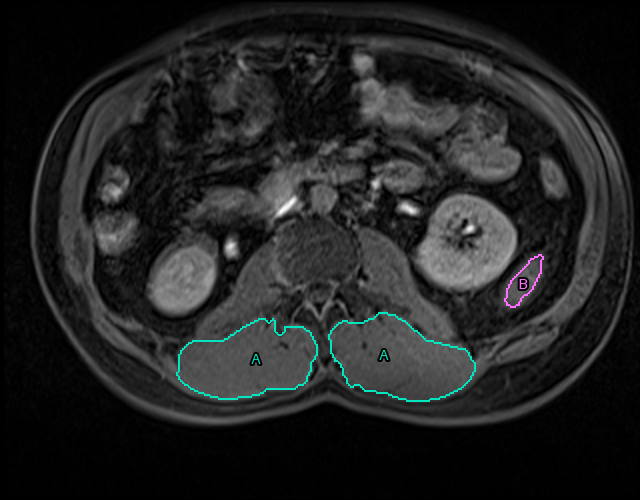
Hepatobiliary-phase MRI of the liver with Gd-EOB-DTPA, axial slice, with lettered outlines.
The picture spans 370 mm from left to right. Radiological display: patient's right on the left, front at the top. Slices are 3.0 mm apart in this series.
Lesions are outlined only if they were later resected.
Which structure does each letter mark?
A: paraspinal musculature
B: spleen